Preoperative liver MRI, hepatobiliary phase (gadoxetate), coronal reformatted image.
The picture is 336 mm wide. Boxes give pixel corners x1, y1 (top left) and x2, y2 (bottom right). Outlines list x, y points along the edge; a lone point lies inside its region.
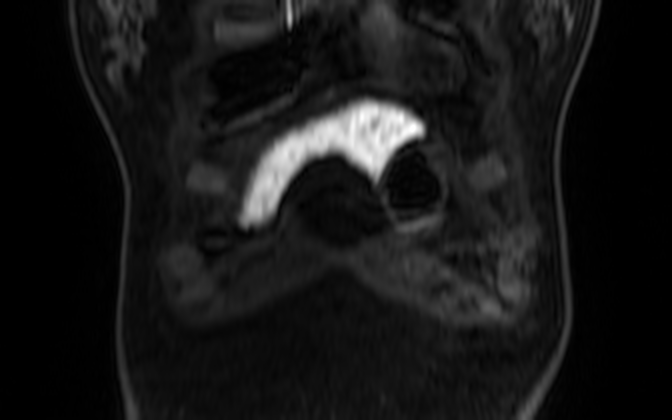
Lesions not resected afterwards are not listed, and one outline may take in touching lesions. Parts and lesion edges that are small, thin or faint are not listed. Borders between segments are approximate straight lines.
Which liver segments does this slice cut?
Segments II and III.
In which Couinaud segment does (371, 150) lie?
Segment III.